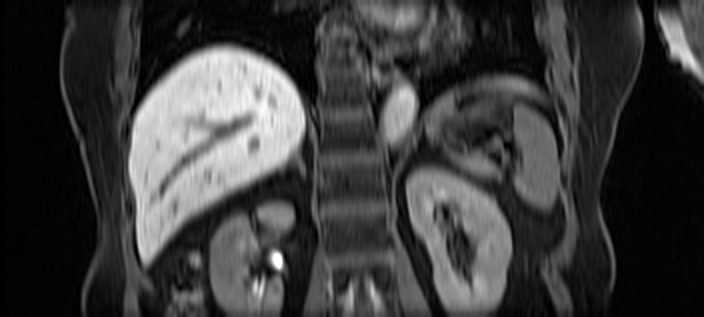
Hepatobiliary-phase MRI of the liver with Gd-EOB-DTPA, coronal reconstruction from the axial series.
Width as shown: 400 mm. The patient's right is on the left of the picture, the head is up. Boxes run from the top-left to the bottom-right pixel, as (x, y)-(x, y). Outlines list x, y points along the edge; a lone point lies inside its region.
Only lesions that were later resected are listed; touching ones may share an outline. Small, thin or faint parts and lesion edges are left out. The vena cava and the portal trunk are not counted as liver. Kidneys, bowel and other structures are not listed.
Liver: outline (208, 48) (239, 48) (241, 53) (254, 53) (272, 63) (297, 91) (305, 117) (303, 130) (284, 163) (186, 216) (145, 263) (138, 246) (138, 202) (130, 178) (134, 122) (154, 85) (160, 85) (179, 63) (187, 63) (195, 53) (206, 53). The spleen occupies outline (437, 95) (450, 95) (451, 96) (451, 99) (453, 101) (453, 104) (455, 107) (455, 114) (454, 115) (433, 115) (432, 114) (432, 107) (436, 104) (436, 96) and outline (456, 159) (491, 159) (489, 167) (491, 169) (496, 169) (497, 172) (496, 173) (475, 173) (474, 170) (470, 167) (470, 165) (468, 163) (457, 163) and outline (517, 100) (528, 100) (529, 109) (538, 111) (545, 117) (555, 144) (559, 172) (555, 194) (551, 204) (544, 210) (533, 205) (528, 196) (516, 188) (520, 170) (526, 167) (526, 159) (522, 157) (522, 149) (514, 130) (514, 107).
This slice passes through no resected lesion.